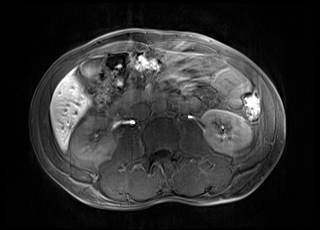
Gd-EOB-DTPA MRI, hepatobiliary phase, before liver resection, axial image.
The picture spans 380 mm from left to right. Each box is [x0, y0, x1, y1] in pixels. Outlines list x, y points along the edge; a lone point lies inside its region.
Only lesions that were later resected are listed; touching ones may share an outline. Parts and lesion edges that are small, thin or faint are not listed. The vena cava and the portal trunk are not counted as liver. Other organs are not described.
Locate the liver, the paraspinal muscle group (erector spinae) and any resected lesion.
The liver lies at outline 70,73 77,82 81,92 87,100 87,103 81,110 80,115 72,126 66,148 63,149 53,128 51,104 56,88. Right paraspinal muscle group (erector spinae): outline 135,169 138,170 142,175 150,173 156,174 157,190 153,195 145,199 135,199 128,193 123,193 117,199 102,191 100,184 101,175 118,175 123,172 127,174. The left paraspinal muscle group (erector spinae) occupies outline 188,162 215,164 225,167 230,172 230,181 223,189 214,193 209,193 212,188 210,185 194,195 188,196 179,193 172,184 172,176.
No lesion that was later resected is cut by this slice.